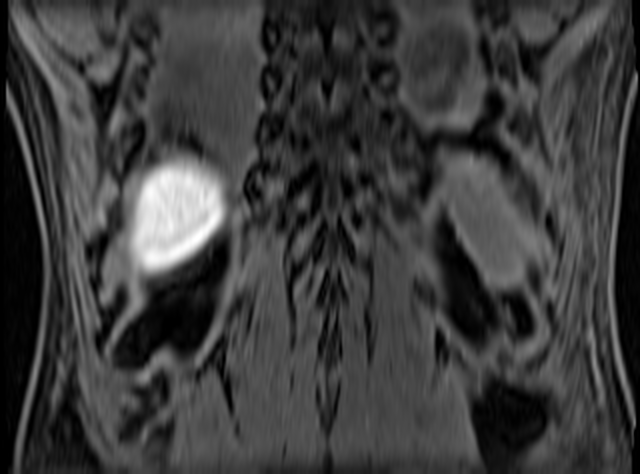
Gadoxetic acid (Gd-EOB-DTPA) enhanced liver MRI, hepatobiliary phase, coronal reconstruction from the axial series.
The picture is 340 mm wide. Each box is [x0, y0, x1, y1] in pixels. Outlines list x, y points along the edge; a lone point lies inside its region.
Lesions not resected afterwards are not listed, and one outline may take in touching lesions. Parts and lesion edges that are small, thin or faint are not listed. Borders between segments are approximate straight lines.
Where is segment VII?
Outline 161,165 196,165 197,169 199,171 205,172 205,176 204,177 153,177 152,172 158,171 160,169.
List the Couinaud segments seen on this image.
Segments VI and VII.
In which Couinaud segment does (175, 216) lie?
Segment VI.